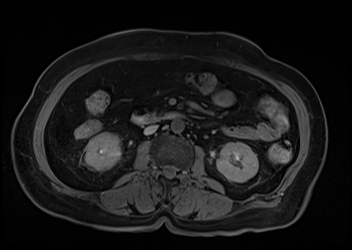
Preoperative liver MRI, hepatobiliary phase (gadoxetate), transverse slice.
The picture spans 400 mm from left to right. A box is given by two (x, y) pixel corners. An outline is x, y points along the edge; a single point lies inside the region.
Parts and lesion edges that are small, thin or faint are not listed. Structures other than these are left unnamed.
{"right paraspinal musculature": "outline (139, 183) (147, 184) (149, 187) (156, 185) (160, 189) (160, 193) (156, 196) (158, 201) (149, 212) (139, 211) (134, 204) (120, 206) (119, 209) (124, 209) (126, 212) (120, 212) (108, 208) (100, 199) (106, 192)", "left paraspinal musculature": "outline (173, 187) (181, 189) (189, 187) (192, 190) (217, 194) (231, 201) (231, 208) (226, 213) (213, 218) (200, 218) (197, 216) (198, 213) (196, 211) (186, 215) (181, 215) (173, 211) (175, 207) (171, 195)"}